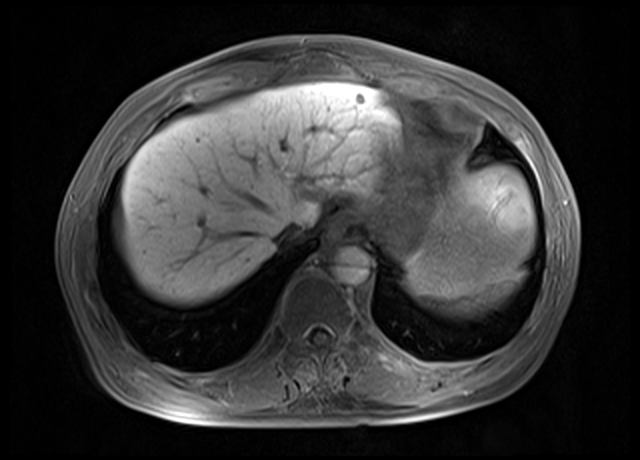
Gadoxetic acid (Gd-EOB-DTPA) enhanced liver MRI, hepatobiliary phase, transverse slice.
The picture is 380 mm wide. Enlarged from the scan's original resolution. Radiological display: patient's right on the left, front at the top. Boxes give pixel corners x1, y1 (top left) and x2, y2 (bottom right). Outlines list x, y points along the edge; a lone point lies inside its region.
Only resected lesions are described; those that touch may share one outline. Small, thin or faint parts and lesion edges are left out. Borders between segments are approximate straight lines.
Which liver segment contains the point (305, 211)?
Segment I.
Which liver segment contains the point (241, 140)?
Segment IV.
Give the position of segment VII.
Outline 198,234 275,235 271,238 271,255 253,271 225,289 197,301 172,301 154,295 142,285 128,263 124,249 126,236 183,238.
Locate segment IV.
Outline 264,90 269,90 297,194 297,199 287,208 287,217 246,193 164,133 170,124 182,118 205,114.
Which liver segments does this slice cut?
Segments I, II, IV, VII and VIII.
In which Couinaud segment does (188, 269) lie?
Segment VII.